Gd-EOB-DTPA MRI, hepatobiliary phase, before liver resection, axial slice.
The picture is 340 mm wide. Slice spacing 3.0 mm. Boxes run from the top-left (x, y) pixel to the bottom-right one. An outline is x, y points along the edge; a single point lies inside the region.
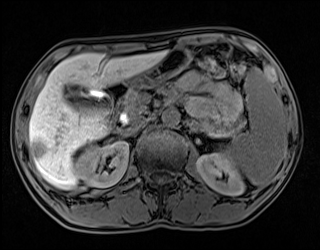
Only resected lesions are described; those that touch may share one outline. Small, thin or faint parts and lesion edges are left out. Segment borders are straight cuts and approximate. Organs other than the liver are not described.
Segment III lies at (117, 69). Segment IV lies at (84, 69). Segment V is seen at (50, 111). Segment VI: (51, 149). Liver lesion: (31, 135) to (47, 159), in segment VI, measuring 27 mm on this slice.